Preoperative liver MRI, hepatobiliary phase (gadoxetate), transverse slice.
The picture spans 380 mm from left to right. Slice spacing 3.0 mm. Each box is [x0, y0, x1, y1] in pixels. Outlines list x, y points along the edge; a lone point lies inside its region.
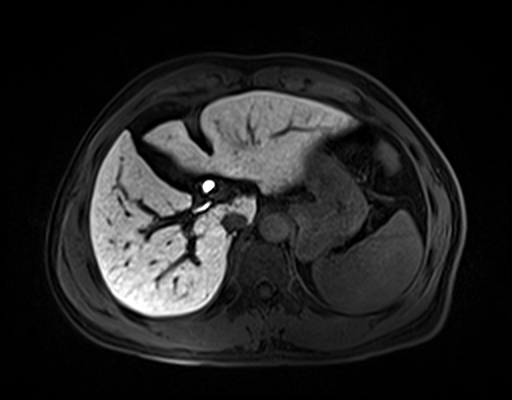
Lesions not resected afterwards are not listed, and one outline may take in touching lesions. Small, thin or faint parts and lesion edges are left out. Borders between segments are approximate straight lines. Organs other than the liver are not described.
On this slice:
- S1: outline 238,196 253,196 255,198 255,215 251,221 248,221 243,215 234,213 233,211 230,211 229,213 220,213 218,211 218,208 222,204 229,204
- S3: outline 246,92 277,92 311,100 343,112 351,123 337,131 324,133 314,141 305,152 301,171 293,181 271,191 262,191 253,179 214,171 214,146 200,123 202,112 210,104
- S4: outline 168,122 181,122 183,124 189,139 202,152 211,156 213,171 186,169 176,161 171,153 146,141 148,132
- S5: outline 124,132 129,134 137,155 164,184 189,196 189,205 169,215 156,215 153,223 147,229 142,229 139,235 92,235 90,208 98,172 110,148 and outline 212,210 217,210 221,214 219,221 216,221 215,223 200,223 199,225 196,225 196,222 202,216 205,216 208,212 211,212
- S6: outline 216,222 229,238 225,265 213,293 197,309 171,315 148,315 126,305 108,287 98,265 92,236 141,234 149,238 152,234 179,232 185,238 185,255 191,258 196,245 194,226
No lesion that was later resected is cut by this slice.